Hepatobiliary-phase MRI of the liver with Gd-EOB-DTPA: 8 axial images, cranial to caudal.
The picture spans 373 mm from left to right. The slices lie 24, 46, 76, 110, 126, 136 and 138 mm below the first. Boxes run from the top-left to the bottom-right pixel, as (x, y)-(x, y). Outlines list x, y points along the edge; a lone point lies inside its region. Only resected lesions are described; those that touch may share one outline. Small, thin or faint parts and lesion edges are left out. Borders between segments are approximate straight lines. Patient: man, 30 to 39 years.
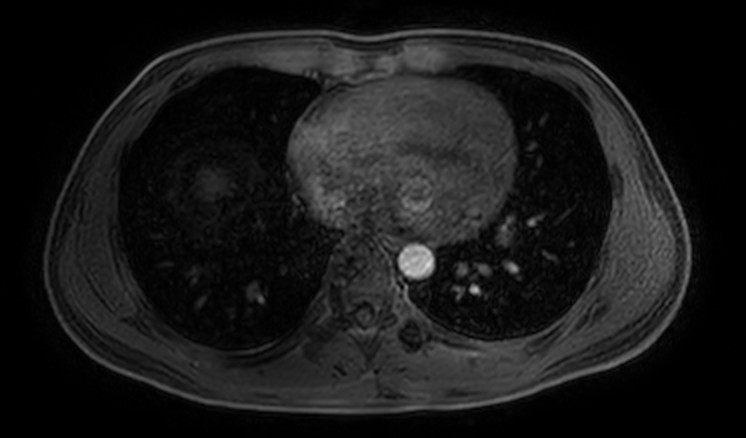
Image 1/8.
Shows segment VIII.
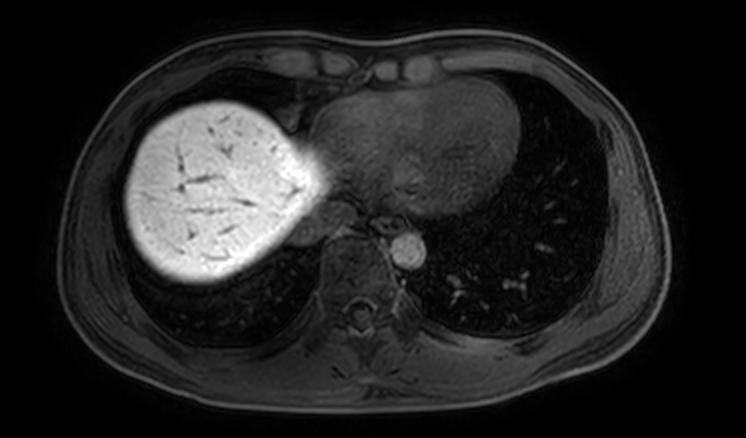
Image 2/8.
Shows segments II, IV, VII and VIII.
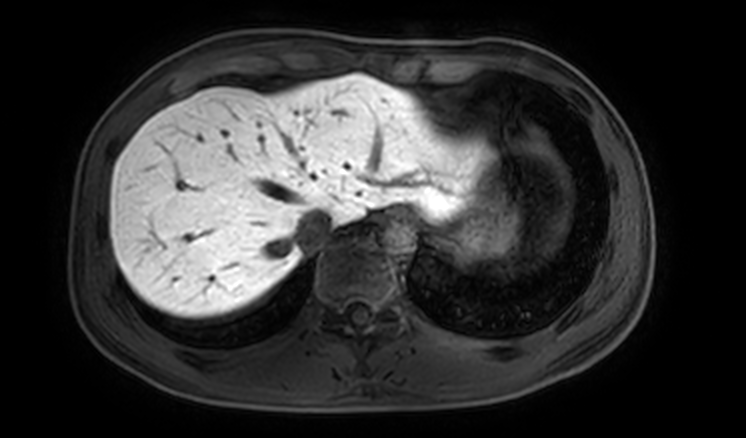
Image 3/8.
Shows segments I, II, IV, VII and VIII.
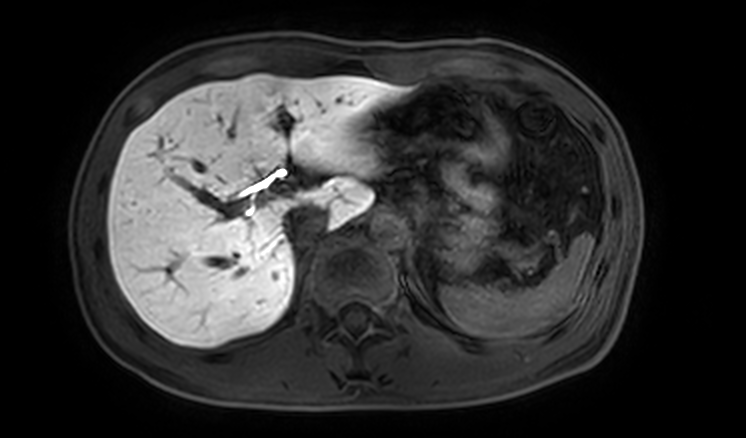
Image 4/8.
Shows segments I, III, IV, V and VI.
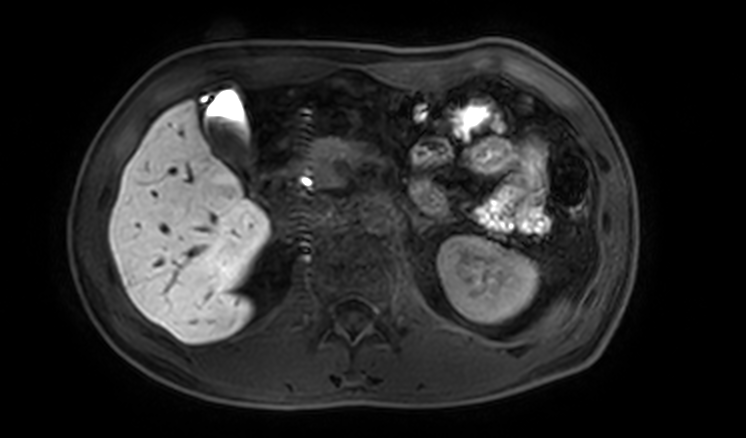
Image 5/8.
Shows segments IV, V and VI.
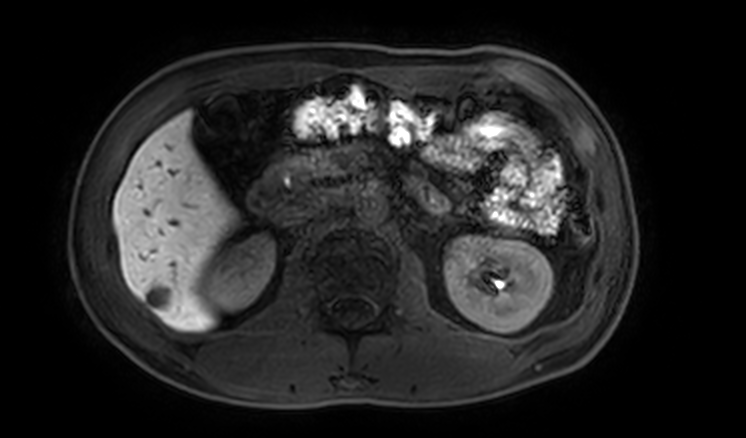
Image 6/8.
Shows segments V and VI. Hepatic lesion at (146, 284)-(171, 309), in segment VI, longest diameter 14 mm here, hypointense to the surrounding liver.
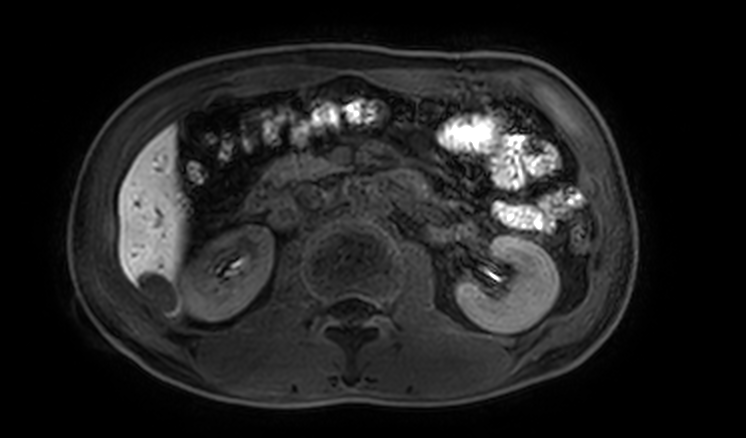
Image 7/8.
Shows the liver. Hepatic lesion at (138, 272)-(177, 313), 24 mm across on this slice, hypointense relative to the liver.
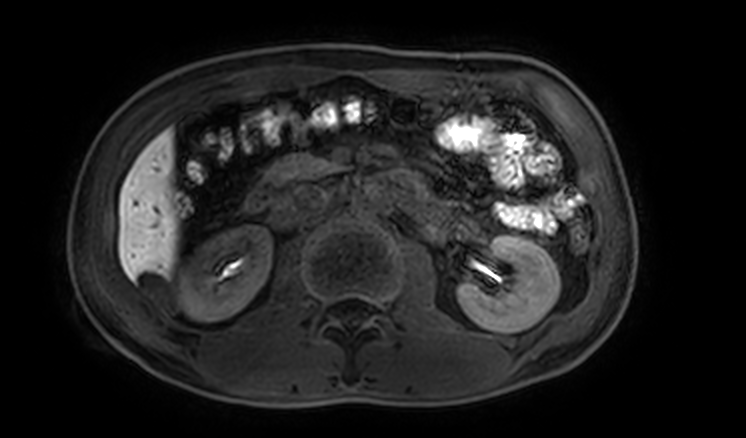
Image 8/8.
Shows the liver. Hepatic lesion at (136, 272)-(177, 313), 26 mm across on this slice, hypointense relative to the liver.
Overall: hepatic lesion, up to 26 mm across; later resected. Pathology result on record: malignant liver tumor, subtype not specified. Non-tumoral liver on pathology: fibrosis or cirrhosis.